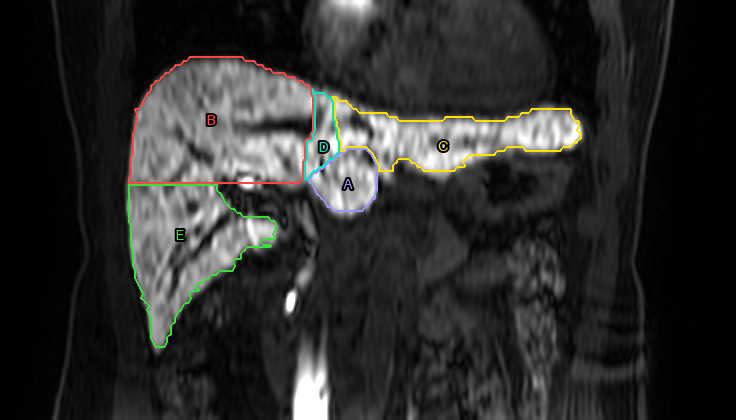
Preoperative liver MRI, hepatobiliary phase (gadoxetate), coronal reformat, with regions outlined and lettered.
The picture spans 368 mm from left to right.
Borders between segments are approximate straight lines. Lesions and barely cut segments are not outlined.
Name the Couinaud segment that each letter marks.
A: segment I
B: segment VIII
C: segment II
D: segment IV
E: segment V